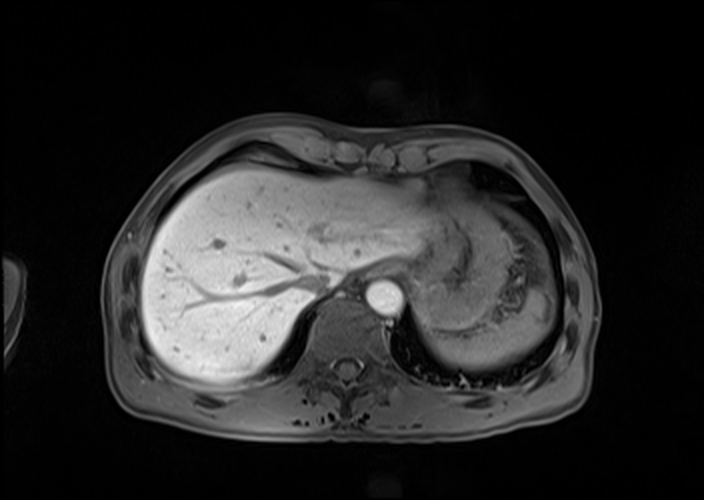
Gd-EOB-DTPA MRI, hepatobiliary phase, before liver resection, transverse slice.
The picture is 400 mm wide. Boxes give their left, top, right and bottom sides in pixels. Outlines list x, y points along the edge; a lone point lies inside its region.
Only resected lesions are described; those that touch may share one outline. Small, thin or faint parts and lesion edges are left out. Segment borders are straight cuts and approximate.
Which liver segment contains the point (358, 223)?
Segment II.
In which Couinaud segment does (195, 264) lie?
Segment VIII.
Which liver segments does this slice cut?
Segments I, II, IV, VII and VIII.
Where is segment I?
Outline (314, 268) (339, 268) (345, 270) (347, 275) (337, 285) (330, 285) (328, 278) (323, 273) (316, 273).